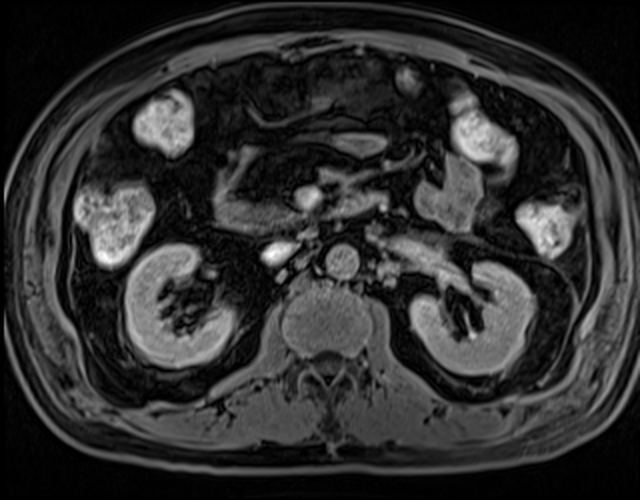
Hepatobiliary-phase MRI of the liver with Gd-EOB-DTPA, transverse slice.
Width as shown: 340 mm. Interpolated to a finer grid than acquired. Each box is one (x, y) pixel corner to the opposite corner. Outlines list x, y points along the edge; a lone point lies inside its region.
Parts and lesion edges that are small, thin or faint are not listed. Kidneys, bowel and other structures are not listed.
On this slice:
- Right paraspinal muscle group (erector spinae): (152, 384) to (319, 445)
- Left paraspinal muscle group (erector spinae): (338, 384) to (509, 443)